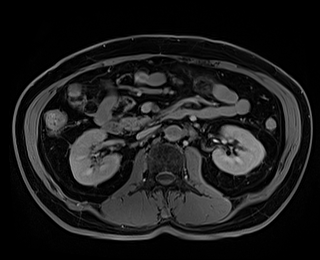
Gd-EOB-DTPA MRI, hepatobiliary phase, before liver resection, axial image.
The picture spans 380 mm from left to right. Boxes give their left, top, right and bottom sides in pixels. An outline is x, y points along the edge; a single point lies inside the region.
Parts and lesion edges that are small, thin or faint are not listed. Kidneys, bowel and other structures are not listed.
The right paraspinal muscle group occupies outline (142, 191) (144, 191) (148, 199) (156, 192) (160, 192) (162, 195) (162, 206) (156, 213) (155, 221) (144, 225) (124, 224) (113, 221) (104, 214) (102, 206) (106, 201) (127, 195) (129, 196) (136, 192). The left paraspinal muscle group is seen at outline (171, 192) (176, 192) (180, 196) (186, 193) (192, 193) (198, 196) (226, 200) (230, 204) (230, 209) (225, 216) (213, 222) (197, 224) (182, 223) (177, 220) (176, 216) (169, 206) (168, 197).